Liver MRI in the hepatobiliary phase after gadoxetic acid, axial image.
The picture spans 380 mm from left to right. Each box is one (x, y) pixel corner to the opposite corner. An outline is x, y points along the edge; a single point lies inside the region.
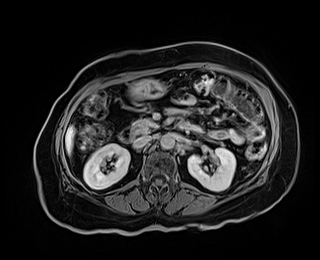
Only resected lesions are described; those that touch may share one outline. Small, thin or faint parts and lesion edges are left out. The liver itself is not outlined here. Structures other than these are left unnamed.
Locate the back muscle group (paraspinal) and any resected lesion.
The right back muscle group (paraspinal) is seen at (104, 189) to (155, 214). The left back muscle group (paraspinal) occupies (162, 190) to (214, 215).